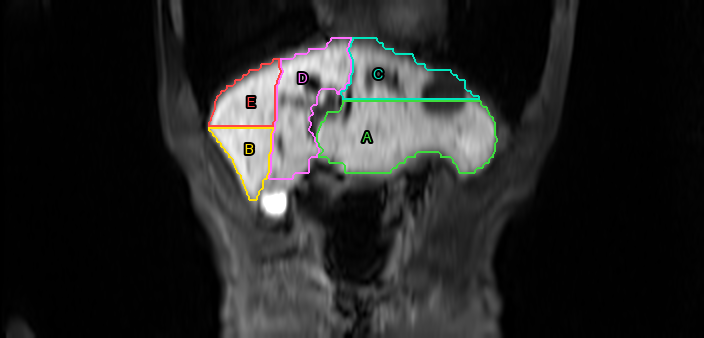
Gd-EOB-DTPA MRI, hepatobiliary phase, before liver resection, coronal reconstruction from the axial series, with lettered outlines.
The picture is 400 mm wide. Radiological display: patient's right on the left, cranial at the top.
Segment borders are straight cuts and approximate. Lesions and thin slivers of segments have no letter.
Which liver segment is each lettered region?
A: segment III
B: segment V
C: segment II
D: segment IV
E: segment VIII